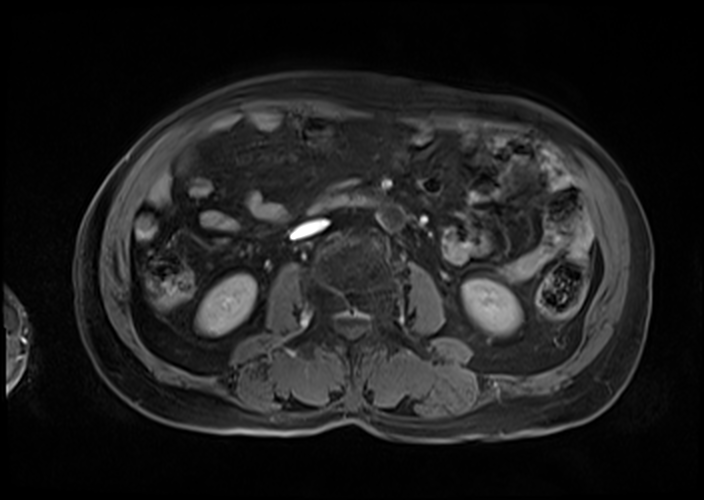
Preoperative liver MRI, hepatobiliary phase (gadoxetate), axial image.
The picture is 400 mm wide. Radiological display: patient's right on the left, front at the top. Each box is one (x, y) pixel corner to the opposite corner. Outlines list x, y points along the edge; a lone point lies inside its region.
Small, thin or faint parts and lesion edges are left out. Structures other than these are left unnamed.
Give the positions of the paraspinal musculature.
The right paraspinal musculature occupies outline 282,352 301,352 312,358 341,356 345,364 343,387 332,389 323,405 304,401 291,391 275,396 283,402 281,407 246,401 238,393 240,378 267,374. The left paraspinal musculature is seen at outline 398,352 415,354 438,366 475,374 479,380 477,401 469,407 437,415 418,411 420,400 411,393 397,403 378,403 376,392 364,377 364,366 374,356 389,358.